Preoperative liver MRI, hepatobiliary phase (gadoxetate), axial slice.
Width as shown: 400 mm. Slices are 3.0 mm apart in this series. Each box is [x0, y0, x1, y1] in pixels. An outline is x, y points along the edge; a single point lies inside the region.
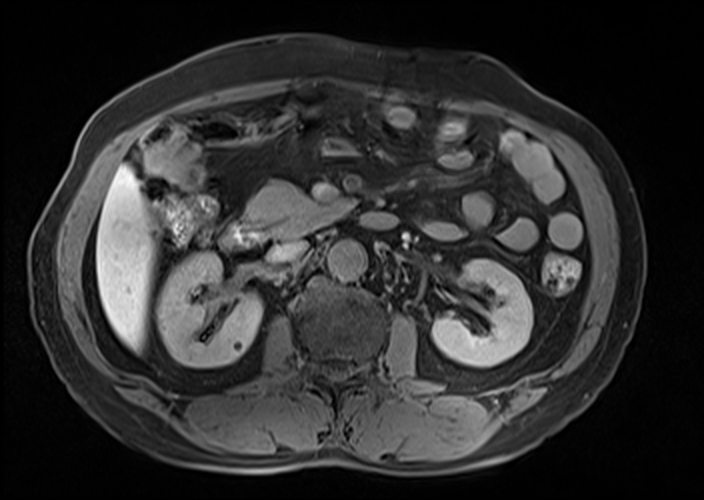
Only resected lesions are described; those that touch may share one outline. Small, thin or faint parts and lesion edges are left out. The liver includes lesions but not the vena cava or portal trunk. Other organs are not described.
On this slice:
- Liver: outline 124,162 131,164 151,242 139,353 114,329 98,283 98,226 108,190
- Right back muscle group (paraspinal): outline 280,392 292,400 302,394 311,394 329,408 331,421 319,434 315,447 290,449 278,445 273,453 224,449 198,433 190,421 190,410 204,402 263,398
- Left back muscle group (paraspinal): outline 356,396 369,396 376,406 382,403 384,396 395,396 402,402 463,400 487,412 487,425 473,443 449,455 423,459 404,459 395,453 366,455 354,445 354,430 346,419 344,402